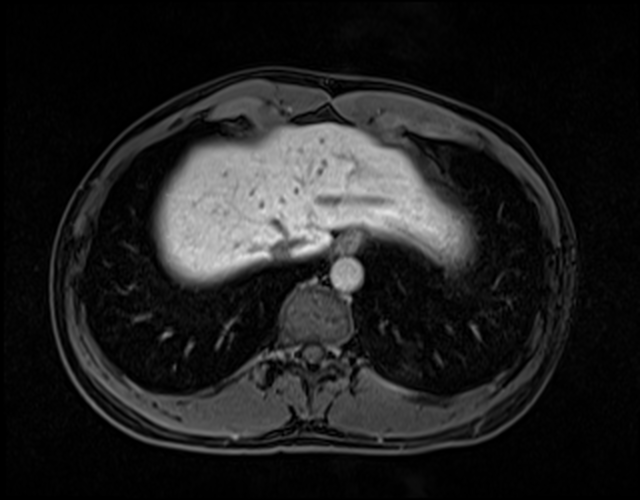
Preoperative liver MRI, hepatobiliary phase (gadoxetate), transverse slice.
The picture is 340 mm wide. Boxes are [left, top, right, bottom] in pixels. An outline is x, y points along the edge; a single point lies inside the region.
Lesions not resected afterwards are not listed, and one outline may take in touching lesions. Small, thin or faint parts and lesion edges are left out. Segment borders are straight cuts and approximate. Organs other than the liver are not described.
Couinaud segment I lies at (312, 239). Couinaud segment II: (353, 180). Couinaud segment IV lies at (276, 172). Couinaud segment VII lies at (209, 265). Couinaud segment VIII is seen at (204, 209).